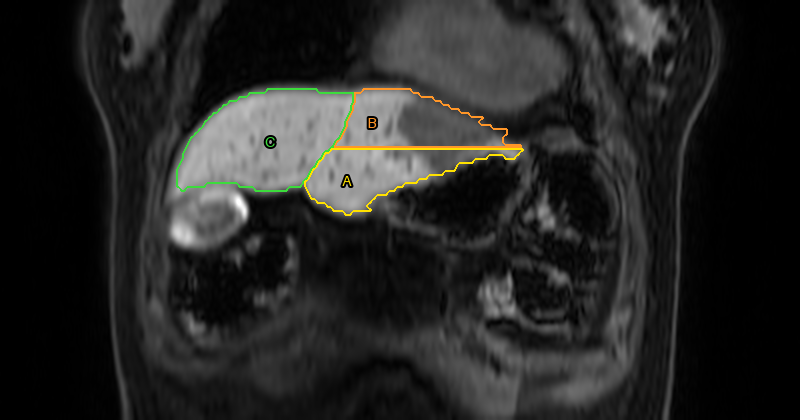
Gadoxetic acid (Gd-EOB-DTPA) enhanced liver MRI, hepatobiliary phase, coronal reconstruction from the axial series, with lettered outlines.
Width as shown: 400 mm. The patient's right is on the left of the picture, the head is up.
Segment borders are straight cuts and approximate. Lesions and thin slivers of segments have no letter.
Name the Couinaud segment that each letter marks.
A: segment III
B: segment II
C: segment IV